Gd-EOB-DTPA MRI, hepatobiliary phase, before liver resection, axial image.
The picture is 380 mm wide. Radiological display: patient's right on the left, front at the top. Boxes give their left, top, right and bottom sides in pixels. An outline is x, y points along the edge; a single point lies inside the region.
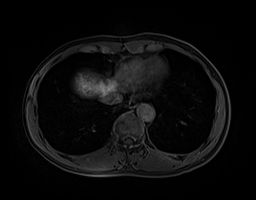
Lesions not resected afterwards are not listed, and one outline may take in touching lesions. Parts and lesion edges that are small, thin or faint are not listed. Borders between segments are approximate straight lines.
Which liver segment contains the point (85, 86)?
Segment VIII (right anterior section, superior).
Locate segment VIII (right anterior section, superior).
Outline (80, 75) (82, 75) (84, 77) (89, 79) (99, 87) (103, 89) (104, 93) (100, 95) (94, 95) (93, 96) (88, 96) (80, 93) (75, 85) (75, 81) (77, 77).
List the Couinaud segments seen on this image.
Segments IV and VIII.